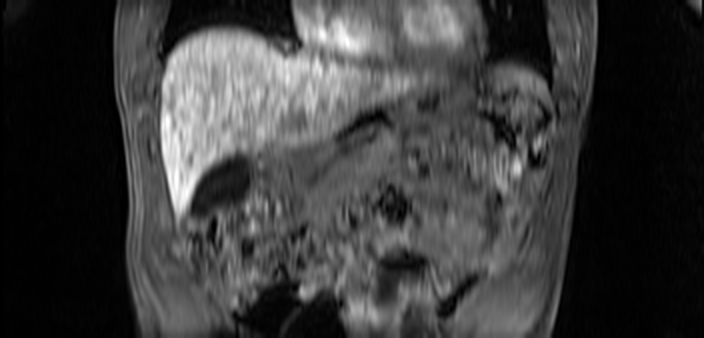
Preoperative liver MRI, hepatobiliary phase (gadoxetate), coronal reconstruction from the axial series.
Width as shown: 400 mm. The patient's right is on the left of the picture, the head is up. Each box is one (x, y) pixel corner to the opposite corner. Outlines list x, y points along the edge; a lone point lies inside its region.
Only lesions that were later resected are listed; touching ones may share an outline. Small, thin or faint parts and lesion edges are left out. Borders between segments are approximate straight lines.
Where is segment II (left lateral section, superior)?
Outline 323,63 354,63 357,69 374,69 377,74 416,74 419,83 412,89 403,89 400,94 391,94 388,99 379,99 376,105 357,110 351,120 306,120 304,111 318,88.
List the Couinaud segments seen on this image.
Segments II, III, IV, V and VIII.
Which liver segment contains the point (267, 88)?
Segment IV (left medial section).
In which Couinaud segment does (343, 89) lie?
Segment II (left lateral section, superior).
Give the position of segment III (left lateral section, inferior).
Outline 306,121 344,121 345,125 332,136 323,136 320,142 300,142 298,147 289,147 290,132 298,132.